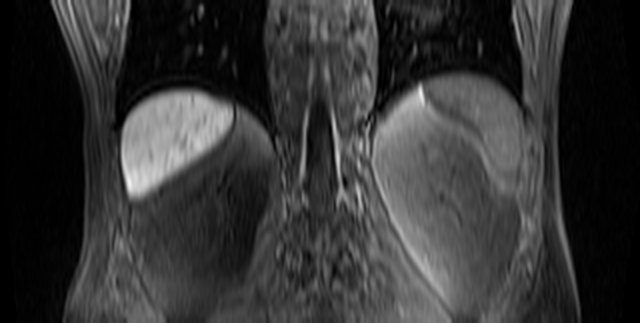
Hepatobiliary-phase MRI of the liver with Gd-EOB-DTPA, coronal reformat.
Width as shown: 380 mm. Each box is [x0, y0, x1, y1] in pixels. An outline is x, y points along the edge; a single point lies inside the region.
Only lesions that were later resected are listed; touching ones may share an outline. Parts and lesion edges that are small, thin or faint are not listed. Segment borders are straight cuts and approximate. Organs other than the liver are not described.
{"segment VI": "[122, 101, 231, 196]", "segment VII": "[154, 91, 209, 100]"}
No lesion that was later resected is cut by this slice.